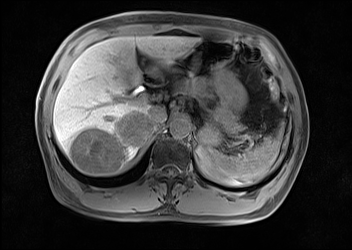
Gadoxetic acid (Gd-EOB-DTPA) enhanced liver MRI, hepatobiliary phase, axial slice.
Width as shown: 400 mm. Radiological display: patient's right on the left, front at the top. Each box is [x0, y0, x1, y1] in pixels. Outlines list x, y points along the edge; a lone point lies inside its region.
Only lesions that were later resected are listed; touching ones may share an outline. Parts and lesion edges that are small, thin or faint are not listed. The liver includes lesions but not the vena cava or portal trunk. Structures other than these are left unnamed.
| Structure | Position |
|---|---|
| liver | outline 143,36 193,37 200,40 172,62 152,57 135,47 140,80 136,84 128,84 124,91 113,99 117,103 143,108 156,123 157,128 135,155 126,160 117,171 108,175 83,172 74,165 57,137 54,108 58,94 72,65 87,49 112,38 |
| spleen | outline 281,124 284,125 284,130 276,156 267,171 258,179 250,181 237,179 220,164 218,160 223,155 243,157 244,154 252,152 262,145 267,137 269,137 272,143 277,137 |
| right paraspinal muscle group | outline 160,183 165,184 165,193 161,195 163,200 157,198 158,203 148,208 108,208 92,204 85,198 86,194 100,194 108,198 119,192 131,190 142,185 154,192 155,187 |
| left paraspinal muscle group | outline 175,184 179,184 184,187 184,189 180,192 181,194 189,192 195,186 205,192 223,198 226,201 250,200 251,201 247,207 233,211 182,211 176,208 176,204 179,201 171,192 |
| liver lesion | outline 133,110 146,113 153,124 151,132 147,135 138,150 130,153 108,175 88,172 74,164 69,153 69,147 82,131 97,127 114,133 116,120; 102 mm across on this slice; darker than the surrounding parenchyma |